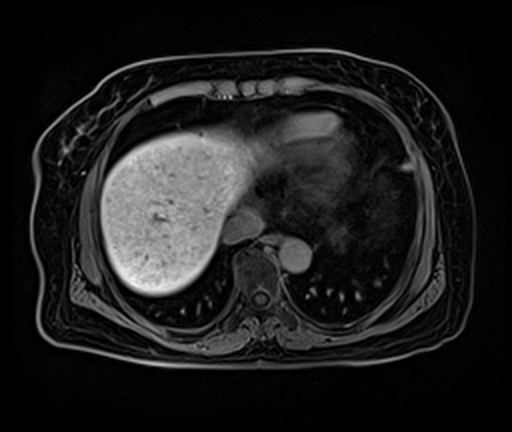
Liver MRI in the hepatobiliary phase after gadoxetic acid, axial slice.
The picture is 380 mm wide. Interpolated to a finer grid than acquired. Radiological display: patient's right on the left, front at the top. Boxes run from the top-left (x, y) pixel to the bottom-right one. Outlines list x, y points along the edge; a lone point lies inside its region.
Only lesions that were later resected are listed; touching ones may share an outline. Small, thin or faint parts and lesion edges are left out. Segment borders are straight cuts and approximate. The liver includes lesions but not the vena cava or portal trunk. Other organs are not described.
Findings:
- Liver: outline 188,132 223,134 249,146 253,150 249,181 245,189 229,204 219,228 213,253 191,281 167,293 138,291 120,277 110,261 102,229 102,192 114,166 134,148 170,134
No resected lesion lies on this slice.